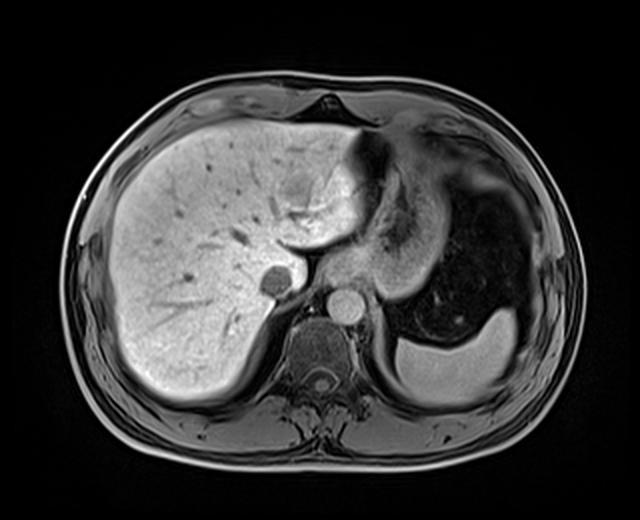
Hepatobiliary-phase MRI of the liver with Gd-EOB-DTPA, transverse slice.
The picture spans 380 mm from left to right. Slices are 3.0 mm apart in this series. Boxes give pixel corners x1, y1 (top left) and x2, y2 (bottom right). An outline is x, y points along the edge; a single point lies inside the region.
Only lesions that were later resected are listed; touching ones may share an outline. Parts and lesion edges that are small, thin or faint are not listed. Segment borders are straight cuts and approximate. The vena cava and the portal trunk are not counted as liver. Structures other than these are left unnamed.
{"liver": "x1=110 y1=120 x2=361 y2=399", "spleen": "x1=398 y1=310 x2=513 y2=401", "hepatic lesion": "x1=280 y1=164 x2=315 y2=209; lying in segment II; longest diameter 28 mm here"}